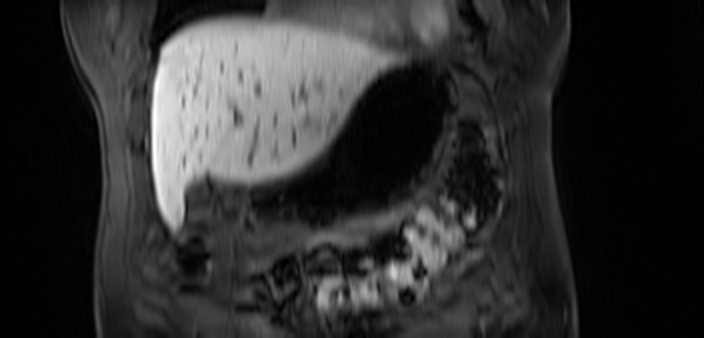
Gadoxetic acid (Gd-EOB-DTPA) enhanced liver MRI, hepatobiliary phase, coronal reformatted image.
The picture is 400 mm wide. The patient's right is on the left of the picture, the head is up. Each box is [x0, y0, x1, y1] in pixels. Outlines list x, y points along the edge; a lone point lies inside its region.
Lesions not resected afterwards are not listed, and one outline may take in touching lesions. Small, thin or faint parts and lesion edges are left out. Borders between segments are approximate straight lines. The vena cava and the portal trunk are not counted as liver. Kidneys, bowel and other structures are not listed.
{"liver": "[150, 21, 401, 231]"}
No lesion that was later resected is cut by this slice.